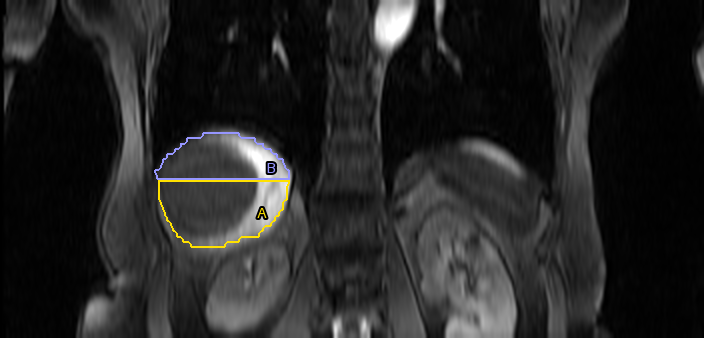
Hepatobiliary-phase MRI of the liver with Gd-EOB-DTPA, coronal reconstruction from the axial series, with regions outlined and lettered.
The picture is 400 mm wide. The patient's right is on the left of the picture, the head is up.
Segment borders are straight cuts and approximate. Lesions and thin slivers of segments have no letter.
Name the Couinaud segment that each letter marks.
A: Couinaud segment VI
B: Couinaud segment VII